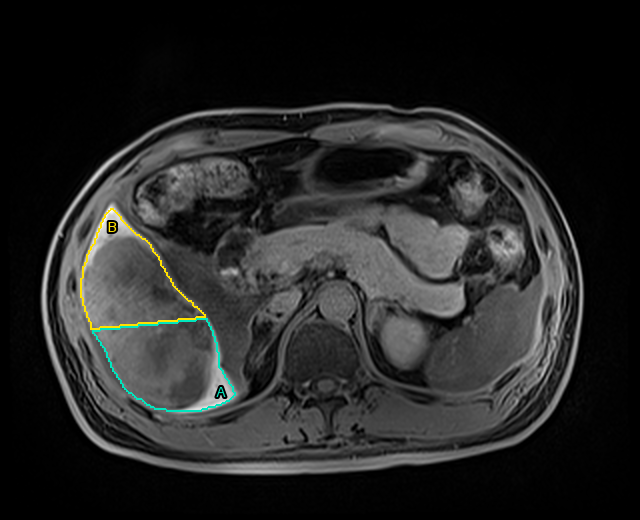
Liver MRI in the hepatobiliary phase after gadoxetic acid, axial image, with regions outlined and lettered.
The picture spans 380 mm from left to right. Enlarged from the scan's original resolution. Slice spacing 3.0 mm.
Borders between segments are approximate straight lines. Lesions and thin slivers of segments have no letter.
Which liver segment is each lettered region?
A: segment VI
B: segment V